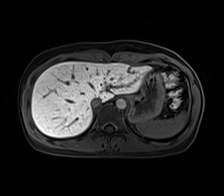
Gadoxetic acid (Gd-EOB-DTPA) enhanced liver MRI, hepatobiliary phase, axial slice.
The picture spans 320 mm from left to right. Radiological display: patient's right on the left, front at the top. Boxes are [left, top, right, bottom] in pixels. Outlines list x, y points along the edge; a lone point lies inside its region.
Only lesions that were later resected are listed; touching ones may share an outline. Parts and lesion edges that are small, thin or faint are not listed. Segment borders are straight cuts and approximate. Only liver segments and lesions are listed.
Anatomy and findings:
- Segment I: outline 102,91 109,91 113,94 113,96 104,102 102,102 102,100 96,96 97,93
- Segment II: outline 110,63 121,63 131,66 150,66 152,68 143,75 140,84 135,91 114,94 110,91 108,85 108,64
- Segment IV: outline 70,62 89,62 90,63 107,64 107,86 105,90 97,92 93,86
- Segment VII: outline 32,96 76,102 88,102 91,108 90,122 85,129 74,135 58,137 46,134 37,126 34,121 32,115
- Segment VIII: outline 65,62 69,62 95,90 96,94 90,102 32,95 35,83 41,74 50,67